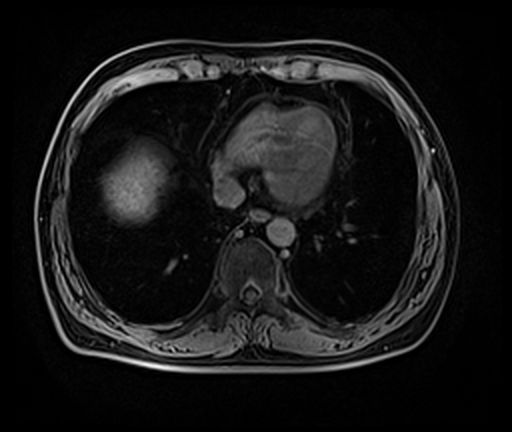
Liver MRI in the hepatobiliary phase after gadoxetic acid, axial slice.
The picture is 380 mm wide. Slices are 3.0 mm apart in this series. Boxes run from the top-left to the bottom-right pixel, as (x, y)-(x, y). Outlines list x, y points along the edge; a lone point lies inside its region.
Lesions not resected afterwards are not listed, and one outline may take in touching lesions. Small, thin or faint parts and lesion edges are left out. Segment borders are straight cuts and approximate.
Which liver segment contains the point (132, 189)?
Segment 8.
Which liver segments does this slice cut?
Segments 4 and 8.
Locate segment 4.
Outline (138, 148) (145, 148) (146, 150) (149, 150) (159, 160) (159, 163) (161, 164) (161, 171) (152, 169) (143, 163) (138, 163) (137, 161) (130, 159) (130, 154).
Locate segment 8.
Outline (128, 158) (163, 174) (155, 209) (145, 219) (124, 219) (116, 215) (106, 199) (106, 174).